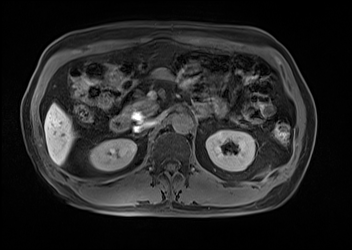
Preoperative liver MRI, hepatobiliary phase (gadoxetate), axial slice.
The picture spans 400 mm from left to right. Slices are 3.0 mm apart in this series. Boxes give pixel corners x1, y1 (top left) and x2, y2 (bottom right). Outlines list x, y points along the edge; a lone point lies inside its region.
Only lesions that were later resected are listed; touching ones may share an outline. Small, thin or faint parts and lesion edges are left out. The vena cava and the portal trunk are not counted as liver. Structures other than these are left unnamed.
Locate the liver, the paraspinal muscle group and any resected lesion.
The liver occupies outline 53,103 57,104 70,119 73,134 73,141 67,152 65,160 61,165 57,165 50,157 45,138 45,119 47,112. Right paraspinal muscle group: outline 143,175 152,178 152,186 157,186 162,181 167,183 169,188 162,194 161,201 153,203 148,200 140,200 133,204 113,204 96,201 83,192 83,190 89,187 110,188. Left paraspinal muscle group: outline 197,174 224,187 251,187 257,189 259,192 255,198 237,204 211,204 197,201 188,203 182,201 180,199 181,195 177,193 175,188 176,184 184,181 185,185 188,187 191,176.